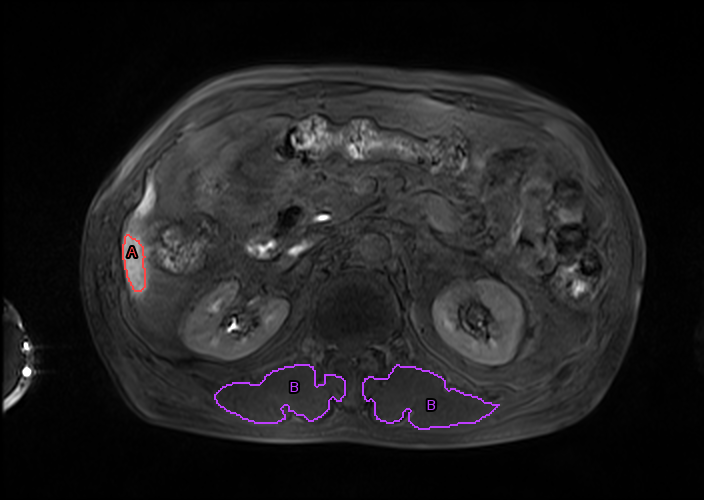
Hepatobiliary-phase MRI of the liver with Gd-EOB-DTPA, axial slice, with lettered outlines.
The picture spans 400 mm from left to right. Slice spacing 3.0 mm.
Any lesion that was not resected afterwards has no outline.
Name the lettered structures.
A: liver
B: paraspinal musculature